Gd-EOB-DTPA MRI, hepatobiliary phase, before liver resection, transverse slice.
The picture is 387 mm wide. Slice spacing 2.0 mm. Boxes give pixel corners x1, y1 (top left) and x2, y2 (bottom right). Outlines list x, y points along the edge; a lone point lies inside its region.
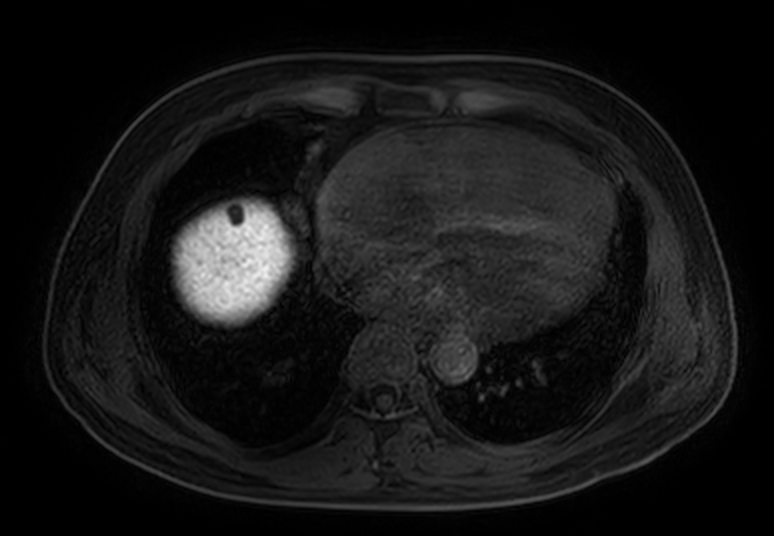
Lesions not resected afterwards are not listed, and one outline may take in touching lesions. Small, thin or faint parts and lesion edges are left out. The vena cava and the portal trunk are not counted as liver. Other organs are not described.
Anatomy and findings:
- Liver: outline 244,192 261,194 289,216 287,275 275,299 249,319 216,321 192,311 182,299 176,275 176,250 180,232 200,212
This slice passes through no resected lesion.